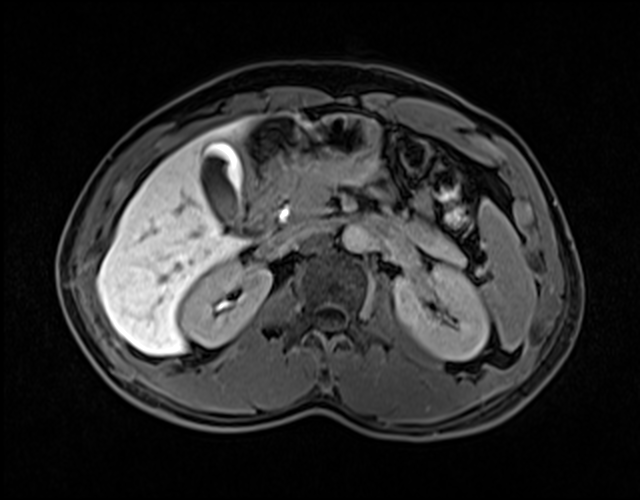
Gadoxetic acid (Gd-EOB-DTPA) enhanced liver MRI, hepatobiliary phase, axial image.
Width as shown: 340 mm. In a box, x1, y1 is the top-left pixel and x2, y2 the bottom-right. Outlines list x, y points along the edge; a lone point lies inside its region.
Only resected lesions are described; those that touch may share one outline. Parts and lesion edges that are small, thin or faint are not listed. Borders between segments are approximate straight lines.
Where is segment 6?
x1=98 y1=246 x2=239 y2=355.
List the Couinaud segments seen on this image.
Segments 5 and 6.
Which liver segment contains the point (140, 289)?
Segment 6.
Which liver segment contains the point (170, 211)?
Segment 5.